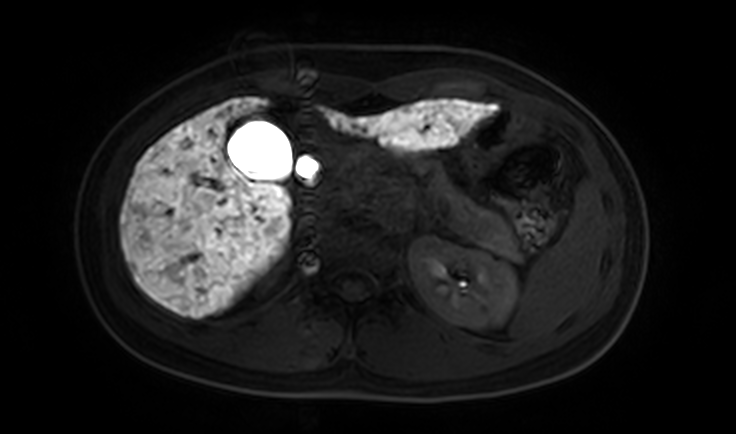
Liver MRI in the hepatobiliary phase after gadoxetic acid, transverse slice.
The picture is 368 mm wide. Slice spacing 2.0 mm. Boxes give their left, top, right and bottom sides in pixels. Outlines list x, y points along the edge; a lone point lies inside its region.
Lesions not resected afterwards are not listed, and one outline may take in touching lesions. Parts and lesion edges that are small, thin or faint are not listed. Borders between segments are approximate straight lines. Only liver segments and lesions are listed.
S3 occupies left=328, top=100, right=495, bottom=155. S4 is seen at left=220, top=96, right=273, bottom=121. S5: left=118, top=108, right=287, bottom=247. S6 occupies outline (284, 224) (287, 245) (281, 257) (261, 277) (240, 289) (225, 307) (201, 319) (188, 319) (152, 301) (138, 287) (120, 251) (126, 246).
No resected lesion lies on this slice.